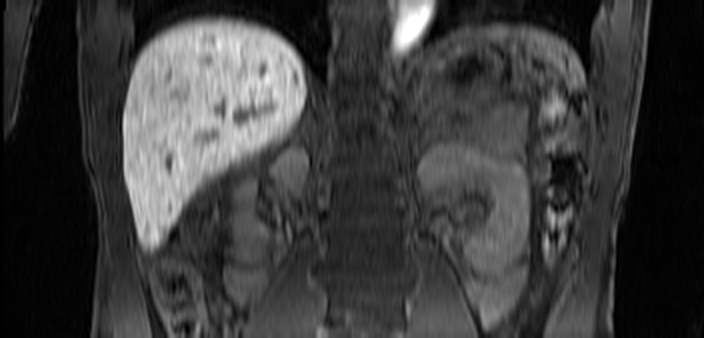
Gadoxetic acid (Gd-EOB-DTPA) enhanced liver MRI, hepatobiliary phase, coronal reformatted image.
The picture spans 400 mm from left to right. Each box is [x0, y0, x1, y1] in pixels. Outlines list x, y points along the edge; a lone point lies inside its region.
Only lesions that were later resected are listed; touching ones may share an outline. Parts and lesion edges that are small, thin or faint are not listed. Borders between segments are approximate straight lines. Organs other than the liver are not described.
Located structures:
- Segment VI: outline 123,132 277,132 277,136 255,136 255,143 267,143 267,146 251,147 247,157 240,163 233,163 220,179 210,179 204,189 197,189 161,246 155,252 140,252 130,196 122,178
- Segment VII: [122, 21, 307, 131]
- Segment VIII: outline 149,47 157,48 157,51 159,53 162,53 165,58 192,58 193,61 192,62 165,62 163,64 162,68 135,68 134,64 138,54 142,51 142,48 148,48
This slice passes through no resected lesion.